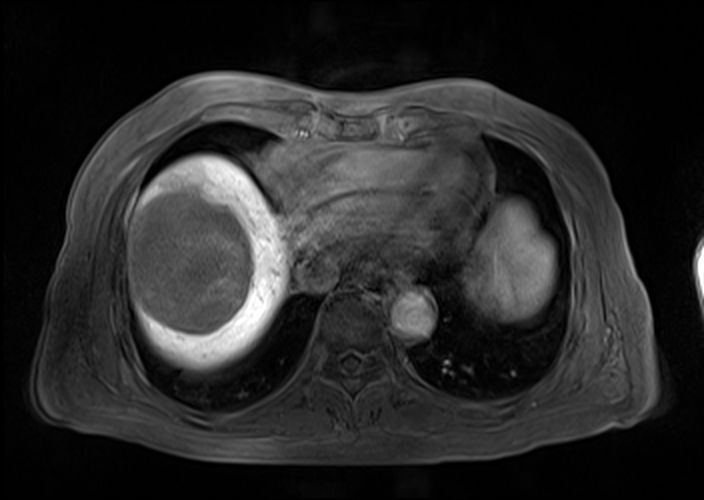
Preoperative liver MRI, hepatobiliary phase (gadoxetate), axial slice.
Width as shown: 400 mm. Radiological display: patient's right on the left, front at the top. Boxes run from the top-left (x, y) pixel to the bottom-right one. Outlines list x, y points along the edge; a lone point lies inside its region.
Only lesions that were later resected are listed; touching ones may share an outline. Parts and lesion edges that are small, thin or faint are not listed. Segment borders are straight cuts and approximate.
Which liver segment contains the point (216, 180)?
Segment 4.
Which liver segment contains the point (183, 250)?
Segment 8.
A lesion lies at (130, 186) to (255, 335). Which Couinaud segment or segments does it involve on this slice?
Segment 8, partly also segment 7.
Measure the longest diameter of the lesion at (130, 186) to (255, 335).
About 88 mm.
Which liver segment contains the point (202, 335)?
Segment 7.
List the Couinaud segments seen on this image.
Segments 4, 7 and 8.
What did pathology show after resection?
Hepatocellular carcinoma.